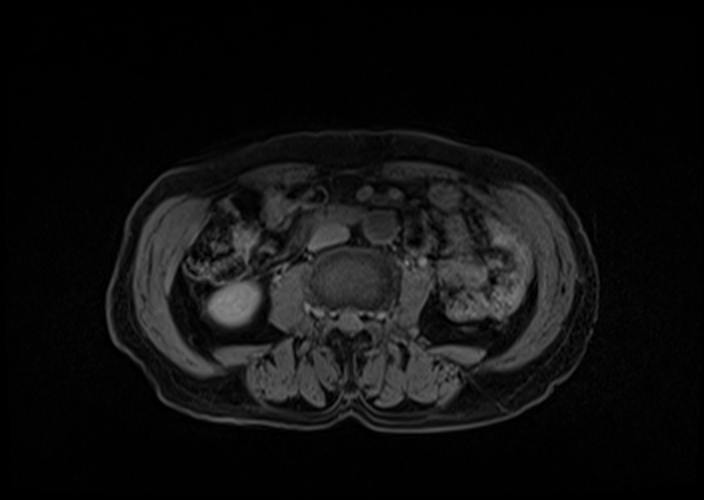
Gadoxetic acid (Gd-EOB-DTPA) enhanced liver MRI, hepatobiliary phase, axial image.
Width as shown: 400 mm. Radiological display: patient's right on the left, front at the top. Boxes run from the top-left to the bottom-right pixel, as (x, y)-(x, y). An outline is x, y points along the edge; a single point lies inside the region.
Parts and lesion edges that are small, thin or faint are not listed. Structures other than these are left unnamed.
{"right paraspinal musculature": "outline (286, 338) (293, 340) (296, 372) (304, 360) (314, 365) (318, 346) (331, 350) (337, 383) (328, 387) (319, 382) (323, 405) (303, 395) (260, 401) (246, 387) (248, 368) (258, 360) (273, 364) (274, 348)", "left paraspinal musculature": "outline (388, 342) (399, 346) (404, 372) (412, 346) (425, 348) (434, 366) (455, 372) (457, 391) (445, 399) (420, 399) (404, 389) (397, 403) (380, 405) (382, 396) (370, 393) (372, 384) (362, 383) (360, 376) (378, 354) (390, 367)"}